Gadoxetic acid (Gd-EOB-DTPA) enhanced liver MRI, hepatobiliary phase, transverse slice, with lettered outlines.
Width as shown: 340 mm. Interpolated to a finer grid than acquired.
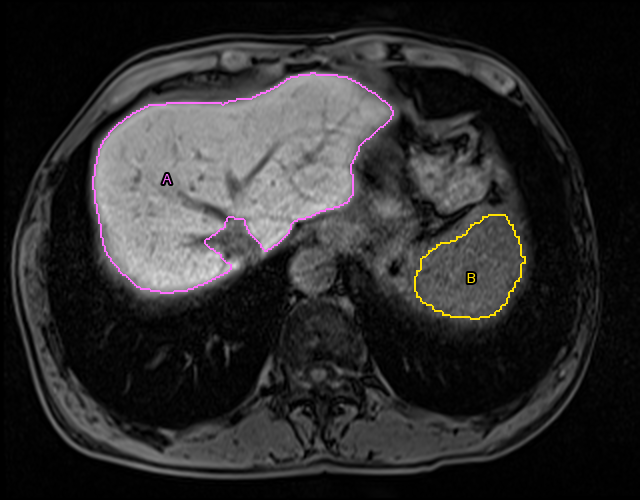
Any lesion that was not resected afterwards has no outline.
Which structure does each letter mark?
A: liver
B: spleen